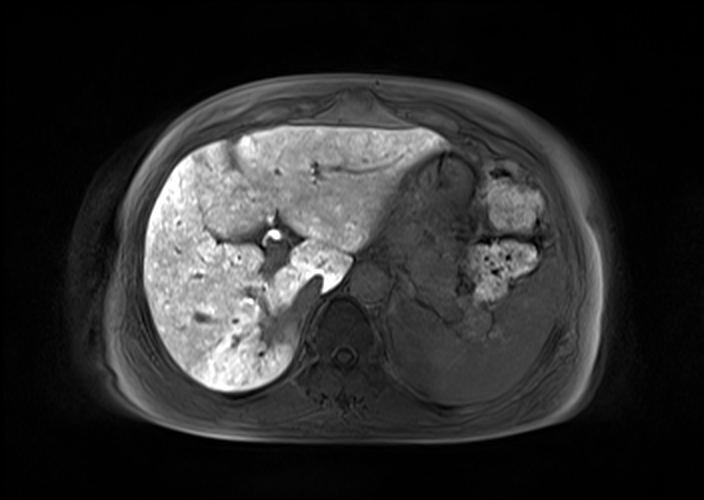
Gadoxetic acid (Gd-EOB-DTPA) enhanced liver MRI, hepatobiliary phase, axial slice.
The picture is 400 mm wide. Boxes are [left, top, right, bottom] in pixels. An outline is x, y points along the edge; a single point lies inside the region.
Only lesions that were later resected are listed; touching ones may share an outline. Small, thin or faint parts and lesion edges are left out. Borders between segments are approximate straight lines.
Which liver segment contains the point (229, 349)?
Segment VI.
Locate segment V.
Outline 166,182 222,230 257,244 272,270 289,262 302,276 313,277 301,286 291,301 152,311 144,291 144,242 148,216.
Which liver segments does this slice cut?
Segments I, III, IV, V and VI.